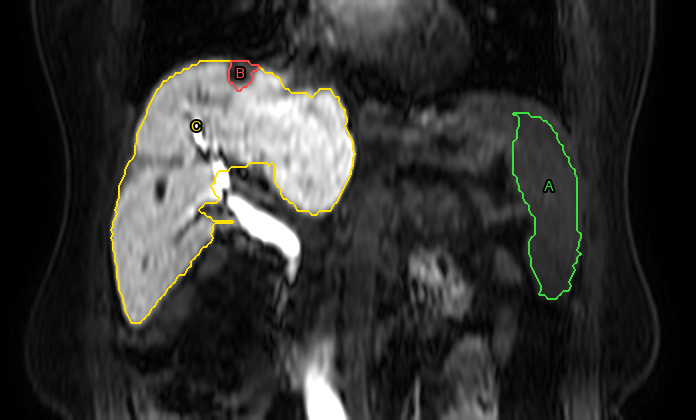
Liver MRI in the hepatobiliary phase after gadoxetic acid, coronal reformat, with lettered outlines.
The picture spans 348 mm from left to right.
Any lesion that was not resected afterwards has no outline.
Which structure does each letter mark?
A: spleen
B: lesion (later resected)
C: liver